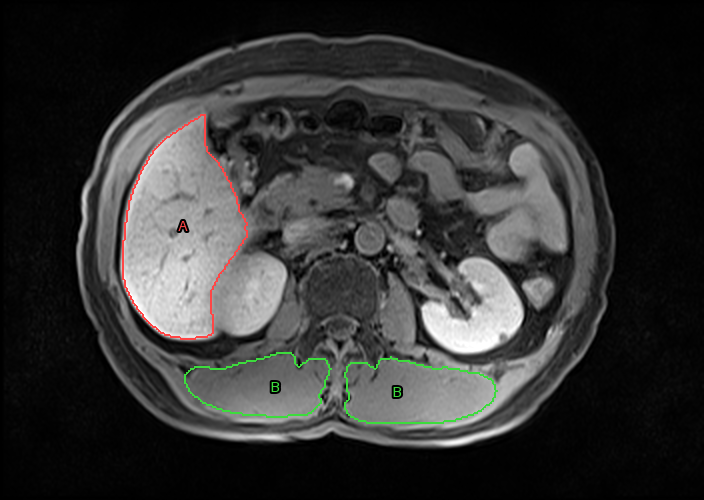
Liver MRI in the hepatobiliary phase after gadoxetic acid, transverse slice, with regions outlined and lettered.
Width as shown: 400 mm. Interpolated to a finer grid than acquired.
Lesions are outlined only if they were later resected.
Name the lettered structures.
A: liver
B: paraspinal muscle group